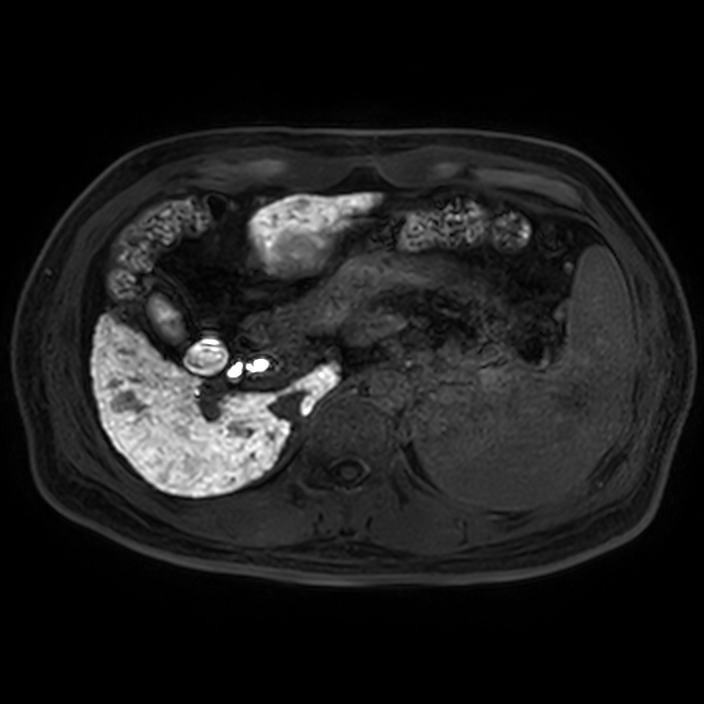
Gadoxetic acid (Gd-EOB-DTPA) enhanced liver MRI, hepatobiliary phase, axial image.
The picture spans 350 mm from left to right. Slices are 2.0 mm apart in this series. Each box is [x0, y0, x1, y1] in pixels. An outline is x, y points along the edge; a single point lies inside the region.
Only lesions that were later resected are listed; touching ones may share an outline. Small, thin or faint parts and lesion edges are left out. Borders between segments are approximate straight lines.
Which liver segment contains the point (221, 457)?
Segment VI.
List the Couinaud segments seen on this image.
Segments I, III, V and VI.
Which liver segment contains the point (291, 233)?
Segment III.
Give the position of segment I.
[296, 366, 337, 417].
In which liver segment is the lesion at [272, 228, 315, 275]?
Segment III.
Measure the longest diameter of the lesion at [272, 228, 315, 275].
About 24 mm.